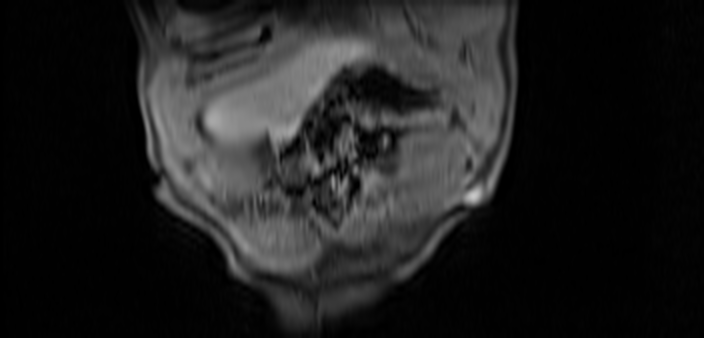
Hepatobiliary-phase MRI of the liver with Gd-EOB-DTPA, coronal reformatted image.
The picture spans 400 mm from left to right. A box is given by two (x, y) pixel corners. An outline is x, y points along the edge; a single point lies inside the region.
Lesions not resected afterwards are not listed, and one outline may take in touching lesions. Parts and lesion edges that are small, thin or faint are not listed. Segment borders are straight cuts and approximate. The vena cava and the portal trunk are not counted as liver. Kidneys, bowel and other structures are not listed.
Located structures:
- Liver: outline (319, 37) (354, 37) (357, 42) (366, 42) (369, 51) (356, 62) (343, 62) (336, 73) (329, 75) (290, 136) (273, 136) (266, 126) (262, 131) (251, 131) (248, 136) (219, 136) (212, 130) (206, 112) (213, 100) (226, 95) (229, 90) (236, 90) (238, 85) (250, 85) (253, 79) (260, 79) (271, 69) (278, 69) (281, 63) (288, 63)
No resected lesion lies on this slice.